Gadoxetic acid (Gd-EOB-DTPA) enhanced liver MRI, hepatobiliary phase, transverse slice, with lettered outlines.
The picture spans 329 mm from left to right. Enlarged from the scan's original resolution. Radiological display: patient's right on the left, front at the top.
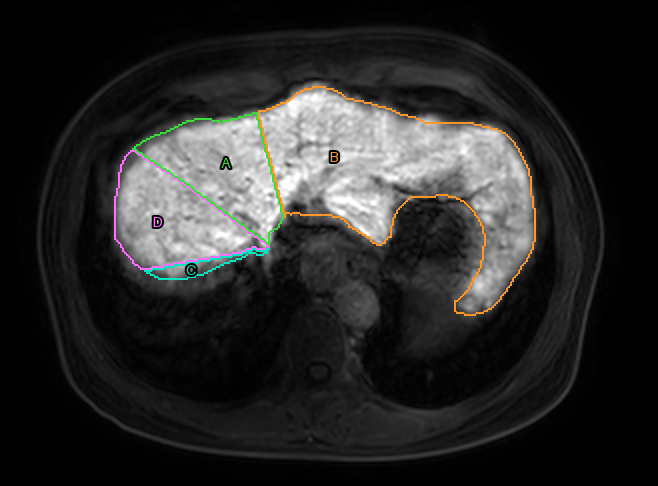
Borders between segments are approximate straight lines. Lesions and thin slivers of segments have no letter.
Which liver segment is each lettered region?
A: S4
B: S2
C: S7
D: S8